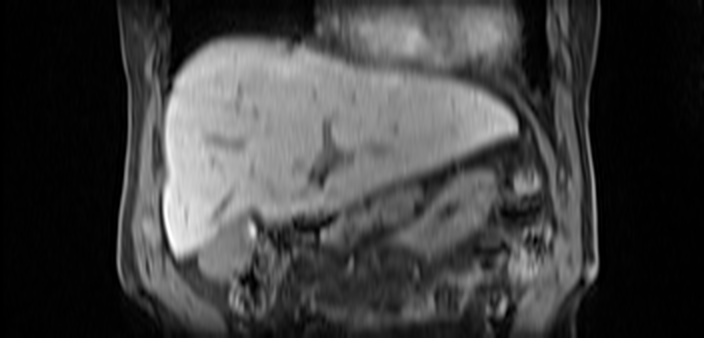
Liver MRI in the hepatobiliary phase after gadoxetic acid, coronal reconstruction from the axial series.
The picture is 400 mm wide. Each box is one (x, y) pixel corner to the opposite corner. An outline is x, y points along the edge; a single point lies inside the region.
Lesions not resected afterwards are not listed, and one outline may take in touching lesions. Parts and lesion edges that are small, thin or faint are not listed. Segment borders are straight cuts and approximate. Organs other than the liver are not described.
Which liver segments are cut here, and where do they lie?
Couinaud segment II lies at (346, 69) to (517, 142). Couinaud segment III lies at outline 345,142 479,146 459,157 449,157 436,168 377,184 356,200 345,200 342,210 320,210 326,180 344,162. Couinaud segment IV: outline 256,32 308,42 351,69 375,69 375,88 345,141 327,147 309,170 309,183 321,191 319,210 299,210 284,226 265,226 260,210 235,216 230,209 230,170 246,162 264,114. Couinaud segment V lies at (164, 153) to (247, 252). Couinaud segment VIII is seen at (166, 32) to (263, 153).